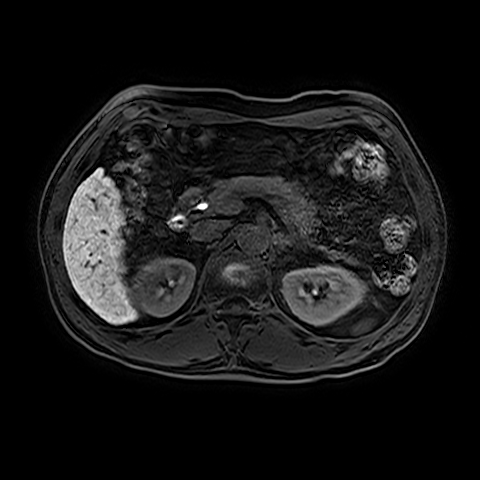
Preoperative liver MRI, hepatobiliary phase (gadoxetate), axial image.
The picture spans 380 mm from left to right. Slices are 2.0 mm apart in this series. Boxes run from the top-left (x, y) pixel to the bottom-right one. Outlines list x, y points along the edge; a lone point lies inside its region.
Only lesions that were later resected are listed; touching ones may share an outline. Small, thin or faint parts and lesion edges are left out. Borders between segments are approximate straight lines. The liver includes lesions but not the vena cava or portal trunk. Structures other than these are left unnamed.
The liver lies at outline 97,169 102,170 103,175 110,180 119,196 118,209 121,223 117,229 116,239 120,248 119,258 122,267 120,278 128,302 136,315 133,319 122,323 109,322 81,298 69,276 63,252 63,236 71,200 77,188. The spleen occupies outline 371,316 375,319 375,327 371,331 359,336 350,336 349,332 351,327 361,323 363,319. Right paraspinal muscle group (erector spinae): outline 198,320 204,320 208,328 218,321 224,321 226,324 229,338 218,340 221,351 213,357 194,358 188,361 165,361 141,355 131,347 131,344 160,338. The left paraspinal muscle group (erector spinae) lies at outline 265,319 275,319 307,342 332,348 340,356 334,361 301,369 281,368 271,361 250,359 246,348 251,342 242,342 240,329 246,323.
This slice passes through no resected lesion.